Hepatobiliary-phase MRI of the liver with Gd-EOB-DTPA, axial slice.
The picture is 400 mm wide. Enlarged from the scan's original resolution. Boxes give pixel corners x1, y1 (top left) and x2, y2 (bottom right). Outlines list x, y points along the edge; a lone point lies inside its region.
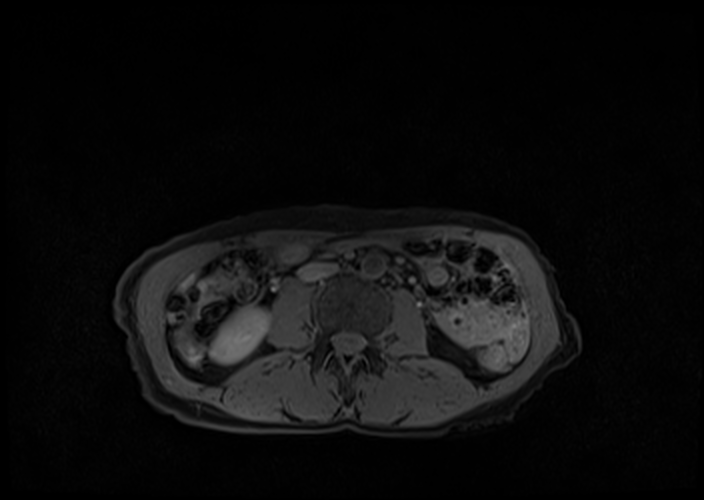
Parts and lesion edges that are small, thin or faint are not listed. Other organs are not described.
Right paraspinal musculature: outline 296,366 305,368 312,386 318,381 318,374 327,372 331,376 339,403 329,415 319,419 296,417 283,405 278,405 275,415 254,417 238,413 222,399 222,394 232,384. The left paraspinal musculature lies at outline 358,372 367,372 378,380 386,372 459,380 469,388 471,401 423,421 410,421 407,415 400,415 393,421 366,419 356,409 358,396 354,393 354,384.